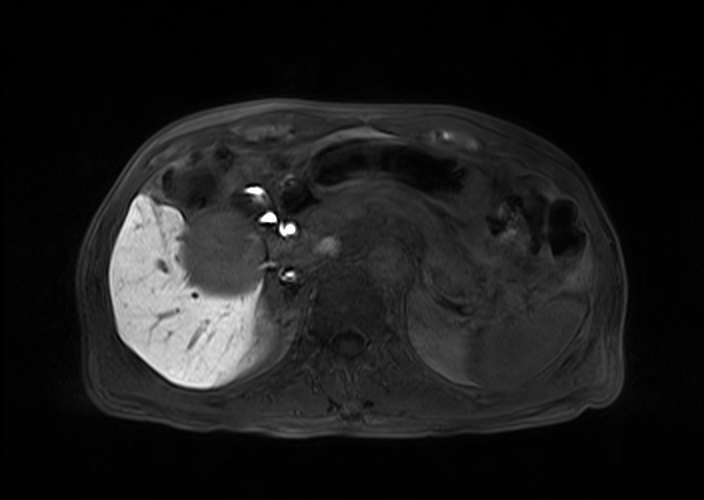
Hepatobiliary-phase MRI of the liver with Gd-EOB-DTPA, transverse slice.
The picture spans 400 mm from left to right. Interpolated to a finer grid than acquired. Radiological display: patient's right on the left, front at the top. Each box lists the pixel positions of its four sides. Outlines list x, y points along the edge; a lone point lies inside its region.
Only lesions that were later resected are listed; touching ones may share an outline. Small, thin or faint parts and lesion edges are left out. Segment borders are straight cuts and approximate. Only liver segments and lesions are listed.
On this slice:
- Segment 5: outline (140, 194) (160, 206) (177, 210) (188, 226) (210, 212) (237, 210) (265, 242) (267, 273) (263, 283) (110, 285) (108, 272) (112, 250) (126, 214)
- Segment 6: outline (188, 284) (263, 284) (251, 318) (251, 339) (259, 357) (243, 375) (225, 385) (203, 389) (178, 385) (126, 345) (118, 333) (110, 286)
- Liver lesion: outline (224, 210) (237, 210) (261, 234) (267, 252) (267, 273) (261, 287) (237, 297) (202, 291) (188, 281) (186, 272) (176, 261) (176, 246) (184, 230) (202, 216); lying in segment 5, extending into segment 6; 54 mm across on this slice; hypointense to the surrounding liver